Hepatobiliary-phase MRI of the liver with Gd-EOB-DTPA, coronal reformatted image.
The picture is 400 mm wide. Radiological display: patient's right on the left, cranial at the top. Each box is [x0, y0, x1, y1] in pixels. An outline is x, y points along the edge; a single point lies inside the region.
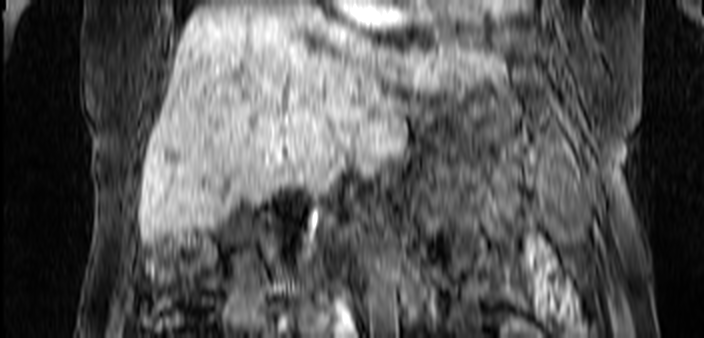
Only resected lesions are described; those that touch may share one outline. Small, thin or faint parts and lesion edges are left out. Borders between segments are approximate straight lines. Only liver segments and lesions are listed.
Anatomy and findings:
- Segment I (caudate lobe): (350, 127)
- Segment II (left lateral section, superior): (411, 73)
- Segment IV (left medial section): (326, 60)
- Segment V (right anterior section, inferior): (200, 169)
- Segment VIII (right anterior section, superior): (246, 57)
This slice passes through no resected lesion.